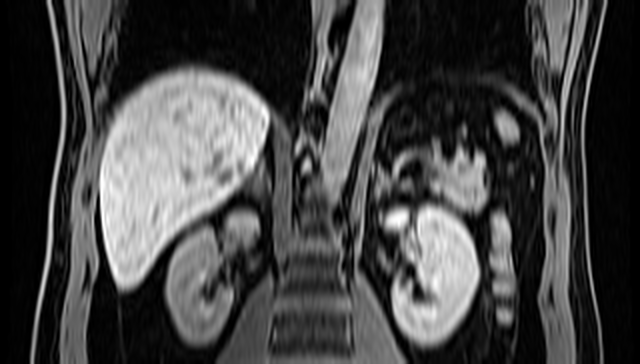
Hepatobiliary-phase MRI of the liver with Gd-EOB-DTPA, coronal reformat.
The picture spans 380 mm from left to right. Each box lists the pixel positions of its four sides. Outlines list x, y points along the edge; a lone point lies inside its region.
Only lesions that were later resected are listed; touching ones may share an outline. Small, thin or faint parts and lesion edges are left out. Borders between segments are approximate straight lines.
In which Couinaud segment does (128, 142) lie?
Segment VIII (right anterior section, superior).
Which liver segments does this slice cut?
Segments V, VI, VII and VIII.